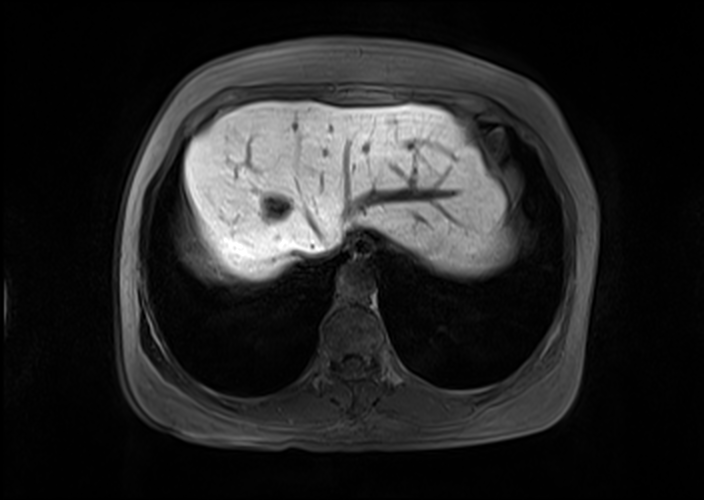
Liver MRI in the hepatobiliary phase after gadoxetic acid, axial slice.
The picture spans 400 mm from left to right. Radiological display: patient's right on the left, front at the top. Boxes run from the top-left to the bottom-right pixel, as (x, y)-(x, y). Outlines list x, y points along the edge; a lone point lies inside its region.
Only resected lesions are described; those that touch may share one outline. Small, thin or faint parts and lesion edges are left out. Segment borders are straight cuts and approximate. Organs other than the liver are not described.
Segment II lies at (411, 173). Segment IV: (312, 143). Segment VII lies at (239, 258). Segment VIII: (235, 186).
No lesion that was later resected is cut by this slice.